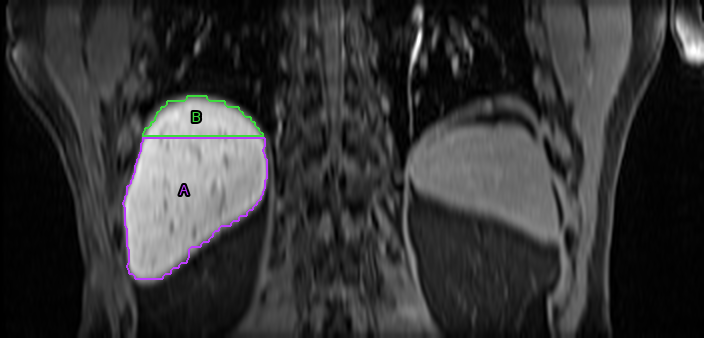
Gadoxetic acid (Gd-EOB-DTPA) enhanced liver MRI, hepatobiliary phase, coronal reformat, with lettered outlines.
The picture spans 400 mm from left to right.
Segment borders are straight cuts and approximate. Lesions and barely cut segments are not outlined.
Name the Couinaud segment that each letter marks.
A: segment VI (right posterior section, inferior)
B: segment VII (right posterior section, superior)